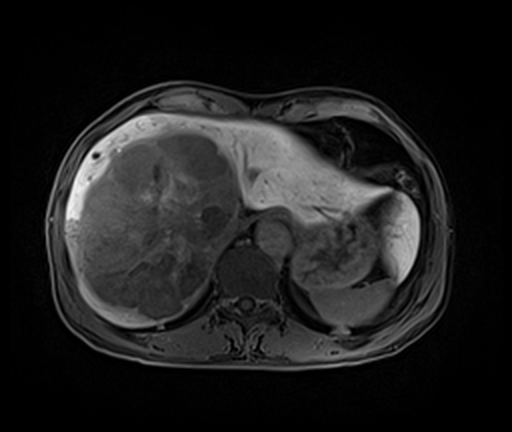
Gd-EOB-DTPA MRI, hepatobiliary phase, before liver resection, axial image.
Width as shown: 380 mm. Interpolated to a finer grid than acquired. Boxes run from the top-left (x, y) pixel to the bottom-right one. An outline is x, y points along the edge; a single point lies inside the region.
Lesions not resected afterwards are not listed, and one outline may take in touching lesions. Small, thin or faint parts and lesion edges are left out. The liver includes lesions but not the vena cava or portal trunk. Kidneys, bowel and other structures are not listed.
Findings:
- Liver: outline 152,110 287,128 346,178 363,178 407,196 419,210 419,243 409,271 396,285 398,270 386,238 400,209 397,193 382,193 325,225 302,223 283,205 244,203 213,244 211,275 183,313 145,329 126,329 98,315 84,301 66,251 68,194 86,150
- Spleen: (310, 280) to (393, 321)
- Lesion: (78, 130) to (237, 319); measuring 146 mm on this slice; hypointense relative to the liver